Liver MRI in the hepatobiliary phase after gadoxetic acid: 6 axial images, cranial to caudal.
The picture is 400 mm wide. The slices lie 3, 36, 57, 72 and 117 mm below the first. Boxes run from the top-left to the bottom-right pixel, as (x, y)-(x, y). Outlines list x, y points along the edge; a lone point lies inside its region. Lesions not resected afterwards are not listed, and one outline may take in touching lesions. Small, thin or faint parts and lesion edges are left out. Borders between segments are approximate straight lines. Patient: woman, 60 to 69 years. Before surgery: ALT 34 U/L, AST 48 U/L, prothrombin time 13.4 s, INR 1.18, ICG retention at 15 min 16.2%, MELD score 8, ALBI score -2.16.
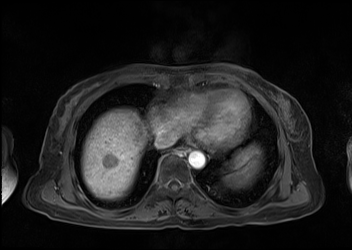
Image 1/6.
Seen here: segments IV, VII and VIII. Focal liver lesion at (103, 154)-(117, 167), lying in segment VII, measuring 18 mm on this slice, hypointense to the surrounding liver.
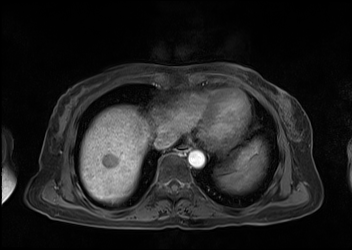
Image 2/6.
Seen here: segments IV, VII and VIII. Focal liver lesion at (102, 154)-(119, 167), lying in segment VII, 20 mm across on this slice, hypointense relative to the liver.
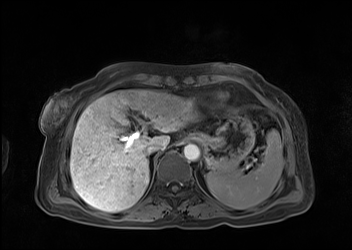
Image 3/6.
Seen here: segments I, II, IV, VII and VIII.
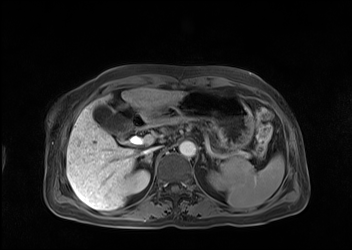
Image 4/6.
Seen here: segments III, IV, V and VI.
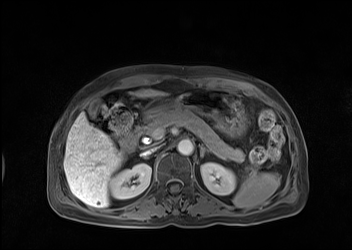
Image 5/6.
Seen here: segments III, V and VI.
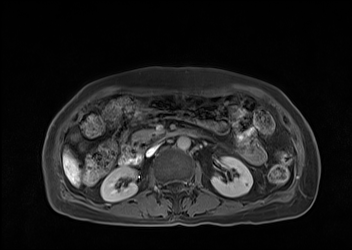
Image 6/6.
Seen here: the liver.
Summary: focal liver lesion in segment VII, up to 20 mm across; later resected. Histology of the resected specimen: hepatocellular carcinoma. Non-tumoral liver on pathology: fibrosis or cirrhosis.
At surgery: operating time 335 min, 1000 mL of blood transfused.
Outcome: post-hepatectomy liver failure, grade B/C.